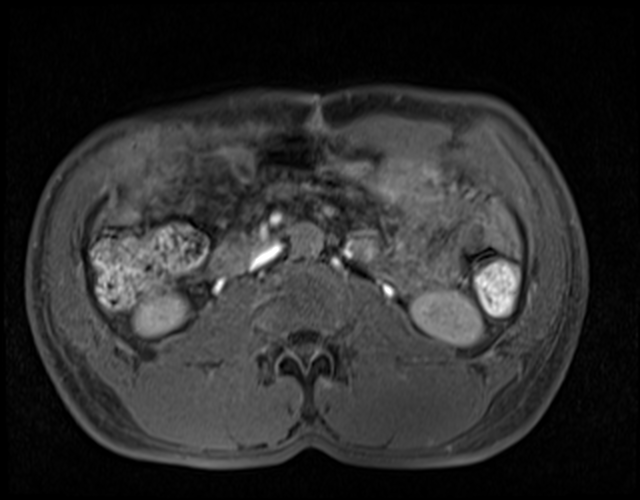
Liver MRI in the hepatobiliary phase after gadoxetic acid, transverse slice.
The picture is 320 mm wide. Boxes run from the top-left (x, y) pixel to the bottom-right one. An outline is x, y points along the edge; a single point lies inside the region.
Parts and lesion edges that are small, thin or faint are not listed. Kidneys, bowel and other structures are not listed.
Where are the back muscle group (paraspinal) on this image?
The right back muscle group (paraspinal) lies at outline 236,356 249,356 255,362 264,386 276,380 297,386 299,411 281,435 253,445 200,447 162,437 138,415 134,386 144,374 164,366 187,366 205,376. Left back muscle group (paraspinal): outline 362,356 391,358 398,370 404,364 449,364 461,368 477,380 479,409 461,427 421,445 402,447 389,441 350,441 330,427 326,414 316,403 316,390 324,378 347,386 348,368.